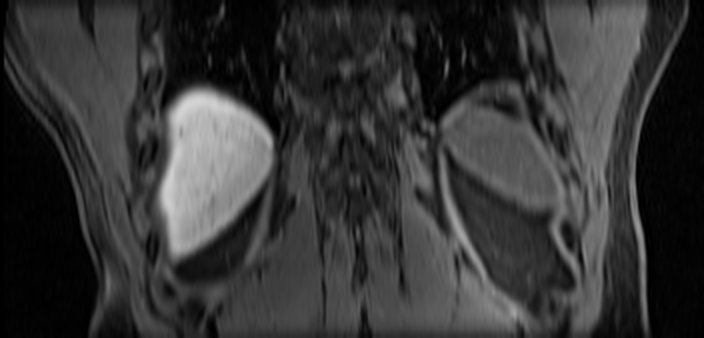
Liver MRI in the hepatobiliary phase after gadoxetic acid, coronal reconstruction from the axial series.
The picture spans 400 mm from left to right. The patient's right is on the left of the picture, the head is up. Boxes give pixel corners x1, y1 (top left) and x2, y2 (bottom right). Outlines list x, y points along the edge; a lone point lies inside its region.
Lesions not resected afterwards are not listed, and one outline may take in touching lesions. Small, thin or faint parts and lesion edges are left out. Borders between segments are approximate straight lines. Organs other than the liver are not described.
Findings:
- Segment 6: (205, 185)
- Segment 7: (200, 116)
No resected lesion lies on this slice.